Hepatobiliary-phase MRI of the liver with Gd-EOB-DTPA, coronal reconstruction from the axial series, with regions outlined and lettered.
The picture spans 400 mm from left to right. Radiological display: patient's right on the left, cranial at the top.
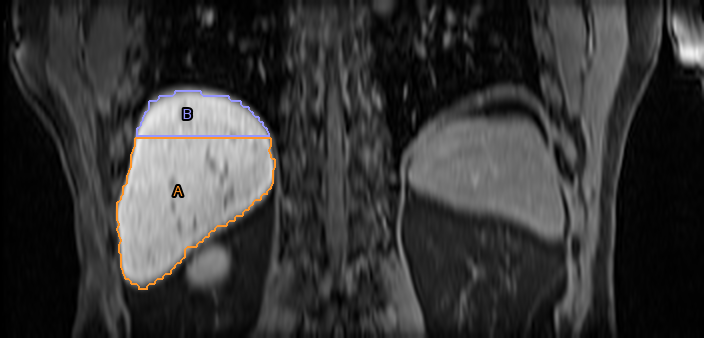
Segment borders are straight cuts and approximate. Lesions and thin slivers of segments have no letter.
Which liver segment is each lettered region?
A: S6
B: S7